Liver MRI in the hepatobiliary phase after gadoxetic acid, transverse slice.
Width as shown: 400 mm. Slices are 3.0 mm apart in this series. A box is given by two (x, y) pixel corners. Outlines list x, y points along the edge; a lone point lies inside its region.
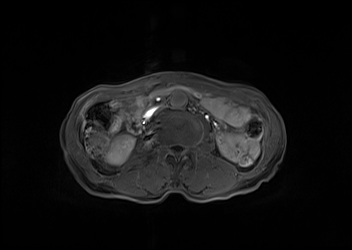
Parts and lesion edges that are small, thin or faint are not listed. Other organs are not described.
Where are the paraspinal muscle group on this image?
The right paraspinal muscle group occupies outline (154, 162) (156, 163) (157, 167) (165, 165) (169, 169) (169, 182) (165, 183) (159, 191) (152, 193) (146, 191) (144, 195) (136, 195) (116, 187) (117, 185) (115, 182) (118, 178) (135, 171) (143, 170). The left paraspinal muscle group lies at (205, 177).